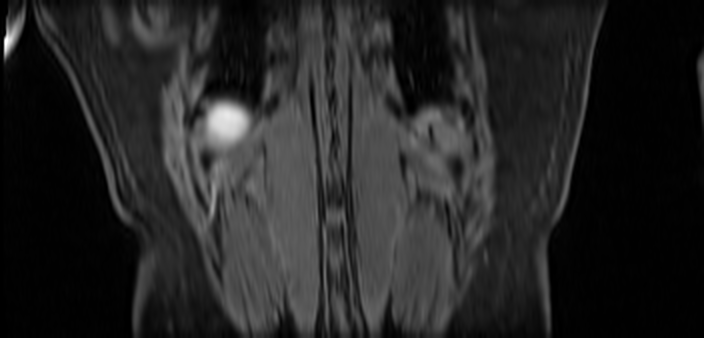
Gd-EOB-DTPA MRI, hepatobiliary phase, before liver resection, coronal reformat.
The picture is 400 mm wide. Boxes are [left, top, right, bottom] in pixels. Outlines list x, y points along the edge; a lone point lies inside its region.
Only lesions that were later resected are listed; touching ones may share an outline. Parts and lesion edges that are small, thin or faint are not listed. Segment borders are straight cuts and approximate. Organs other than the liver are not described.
Segment VI occupies outline 208,132 243,132 243,135 238,142 230,142 228,147 217,147 215,142 208,141. Segment VII occupies outline 223,95 234,95 239,106 247,107 252,126 245,126 243,131 208,131 202,112.
No lesion that was later resected is cut by this slice.